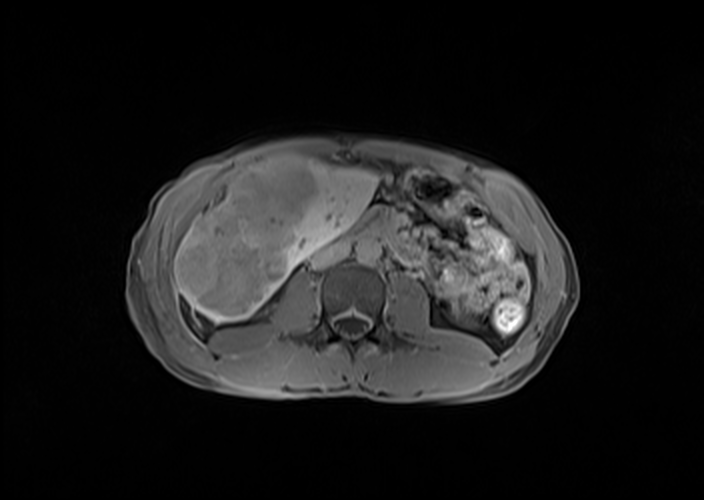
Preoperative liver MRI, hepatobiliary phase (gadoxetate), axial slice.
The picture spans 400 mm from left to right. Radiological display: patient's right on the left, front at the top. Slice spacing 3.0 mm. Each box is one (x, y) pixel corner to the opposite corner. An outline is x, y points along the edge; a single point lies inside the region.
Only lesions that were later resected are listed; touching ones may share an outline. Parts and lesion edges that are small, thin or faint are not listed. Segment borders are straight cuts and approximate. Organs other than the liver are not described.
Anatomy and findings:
- Segment 4: (331, 197)
- Segment 5: (257, 202)
- Segment 6: (226, 273)
- Lesion: (176, 156) to (323, 315); lying in segments 4, 5 and 6; longest diameter 104 mm here